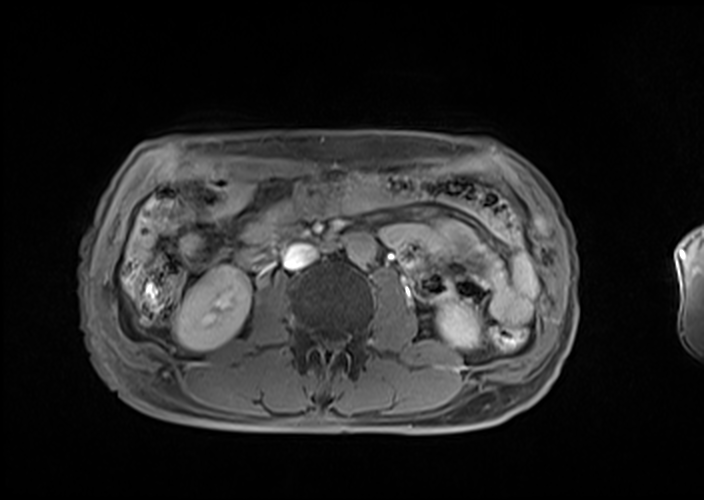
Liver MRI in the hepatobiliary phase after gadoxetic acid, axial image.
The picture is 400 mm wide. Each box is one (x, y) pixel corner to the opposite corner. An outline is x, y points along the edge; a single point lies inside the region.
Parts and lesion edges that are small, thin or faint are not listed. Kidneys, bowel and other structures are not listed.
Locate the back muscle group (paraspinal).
The right back muscle group (paraspinal) lies at (186, 354) to (315, 415). The left back muscle group (paraspinal) is seen at (330, 362) to (457, 415).